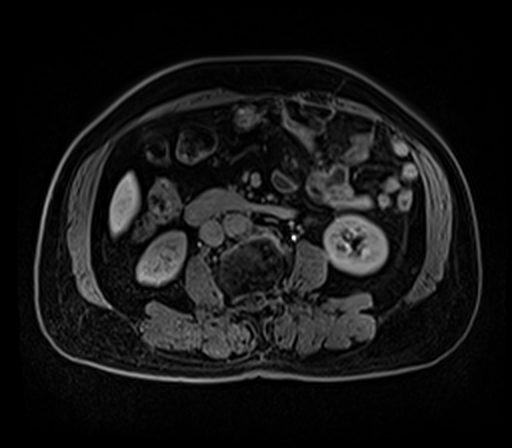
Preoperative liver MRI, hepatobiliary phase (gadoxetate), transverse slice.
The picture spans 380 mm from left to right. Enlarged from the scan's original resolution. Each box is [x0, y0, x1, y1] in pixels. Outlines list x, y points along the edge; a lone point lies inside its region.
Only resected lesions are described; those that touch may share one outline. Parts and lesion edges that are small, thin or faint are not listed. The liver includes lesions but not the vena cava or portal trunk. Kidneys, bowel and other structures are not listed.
The liver lies at [110, 174, 137, 231]. The right back muscle group (paraspinal) occupies [142, 316, 251, 357]. The left back muscle group (paraspinal) lies at [272, 302, 375, 355].